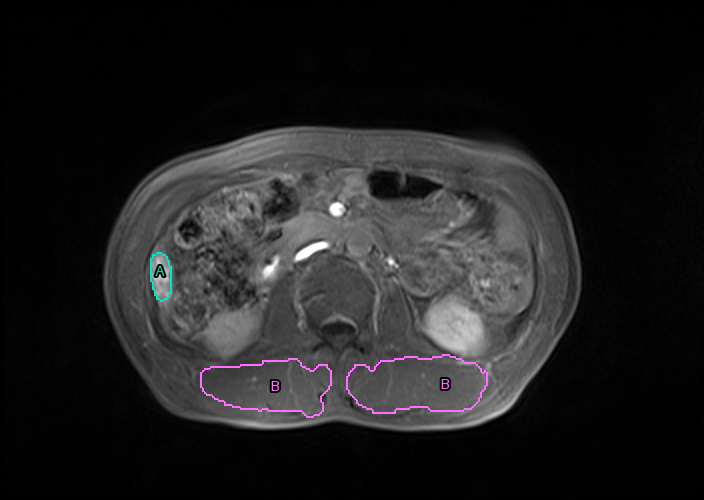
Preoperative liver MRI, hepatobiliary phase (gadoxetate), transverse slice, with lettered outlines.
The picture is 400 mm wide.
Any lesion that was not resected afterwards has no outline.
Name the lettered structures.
A: liver
B: back muscle group (paraspinal)